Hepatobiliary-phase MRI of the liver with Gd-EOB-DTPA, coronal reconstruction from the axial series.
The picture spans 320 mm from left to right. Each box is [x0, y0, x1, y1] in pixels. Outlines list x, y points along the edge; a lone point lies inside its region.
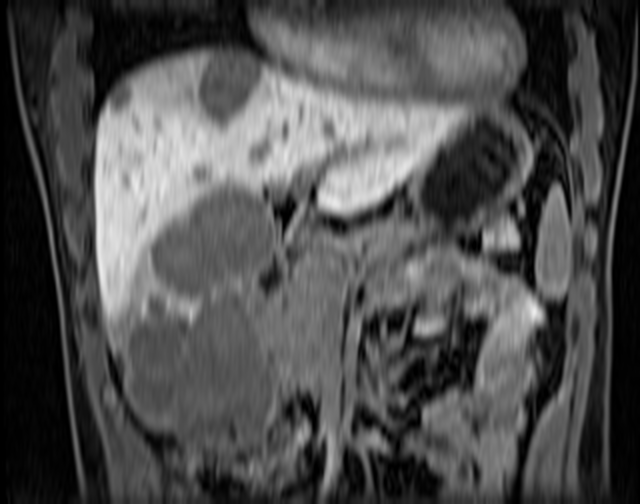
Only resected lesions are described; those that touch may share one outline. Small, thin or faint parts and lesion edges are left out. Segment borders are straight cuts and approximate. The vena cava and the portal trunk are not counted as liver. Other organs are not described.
The liver lies at outline 189,49 250,49 265,70 335,98 465,113 422,167 346,216 318,201 324,167 259,183 283,260 253,288 255,320 269,323 265,355 281,372 277,432 234,461 189,454 132,411 98,271 96,141 108,92. The spleen lies at outline 555,182 559,183 561,194 565,197 563,208 571,250 567,285 563,288 561,299 545,300 538,285 538,239 542,236 546,204 550,201. Focal liver lesion 1: outline 205,182 250,182 271,204 273,257 283,260 253,288 255,320 269,323 265,355 281,372 269,414 277,432 234,461 189,454 132,411 106,292 152,271 158,225 188,210, located in segment 5, 141 mm across on this slice, darker than the surrounding parenchyma. Focal liver lesion 2: outline 121,77 129,78 131,85 131,103 126,118 111,118 108,92 116,89 116,85 120,82, located in segment 8, measuring 22 mm on this slice, hypointense relative to the liver. Focal liver lesion 3 lies at outline 211,49 250,49 253,56 263,57 261,82 251,92 243,117 233,118 230,125 209,125 198,103 196,85, located in segment 8, measuring 43 mm on this slice, hypointense to the surrounding liver.